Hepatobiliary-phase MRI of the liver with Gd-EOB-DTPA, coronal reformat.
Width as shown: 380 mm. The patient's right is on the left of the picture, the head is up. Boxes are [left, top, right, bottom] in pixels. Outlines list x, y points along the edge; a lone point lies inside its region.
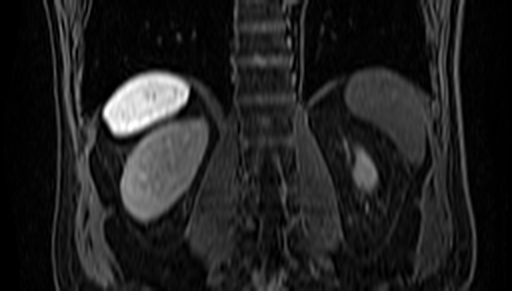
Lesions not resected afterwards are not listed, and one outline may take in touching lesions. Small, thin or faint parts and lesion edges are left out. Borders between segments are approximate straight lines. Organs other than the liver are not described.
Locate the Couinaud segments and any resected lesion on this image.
Couinaud segment VI is seen at [104, 105, 181, 136]. Couinaud segment VII lies at [108, 73, 187, 104].
No resected lesion lies on this slice.